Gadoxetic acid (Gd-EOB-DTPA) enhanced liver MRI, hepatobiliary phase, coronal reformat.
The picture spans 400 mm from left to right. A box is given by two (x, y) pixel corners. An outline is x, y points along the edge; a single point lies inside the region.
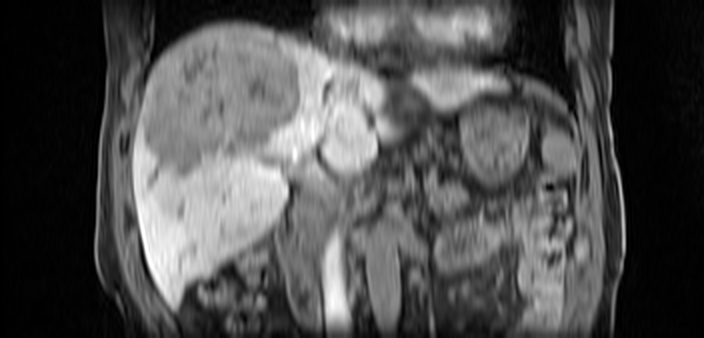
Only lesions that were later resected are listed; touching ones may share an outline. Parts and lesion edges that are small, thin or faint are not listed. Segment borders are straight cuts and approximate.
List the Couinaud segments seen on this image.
Segments 1, 2, 4, 5 and 8.
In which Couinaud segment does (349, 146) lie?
Segment 1.
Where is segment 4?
Outline (328, 63) (336, 63) (339, 69) (348, 69) (353, 74) (353, 94) (345, 94) (326, 120).
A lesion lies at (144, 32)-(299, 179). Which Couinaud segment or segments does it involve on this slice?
Segment 8.
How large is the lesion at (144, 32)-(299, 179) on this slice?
About 98 mm.
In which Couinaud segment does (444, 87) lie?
Segment 2.
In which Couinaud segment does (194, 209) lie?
Segment 5.
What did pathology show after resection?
Hepatocellular carcinoma.